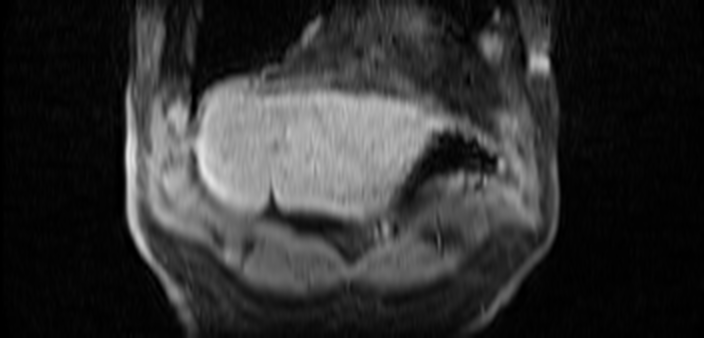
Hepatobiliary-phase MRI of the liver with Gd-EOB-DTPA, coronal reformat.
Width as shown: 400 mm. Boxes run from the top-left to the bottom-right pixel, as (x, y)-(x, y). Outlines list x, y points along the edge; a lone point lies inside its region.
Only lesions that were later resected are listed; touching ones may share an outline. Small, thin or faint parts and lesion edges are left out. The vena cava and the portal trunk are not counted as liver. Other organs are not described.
{"liver": "outline (229, 79) (246, 79) (257, 95) (284, 95) (287, 90) (388, 95) (391, 100) (412, 100) (425, 111) (438, 111) (445, 120) (440, 131) (429, 133) (411, 172) (397, 180) (389, 204) (368, 221) (345, 221) (343, 216) (329, 216) (326, 210) (281, 210) (272, 189) (256, 210) (237, 210) (208, 188) (196, 151) (206, 96)"}